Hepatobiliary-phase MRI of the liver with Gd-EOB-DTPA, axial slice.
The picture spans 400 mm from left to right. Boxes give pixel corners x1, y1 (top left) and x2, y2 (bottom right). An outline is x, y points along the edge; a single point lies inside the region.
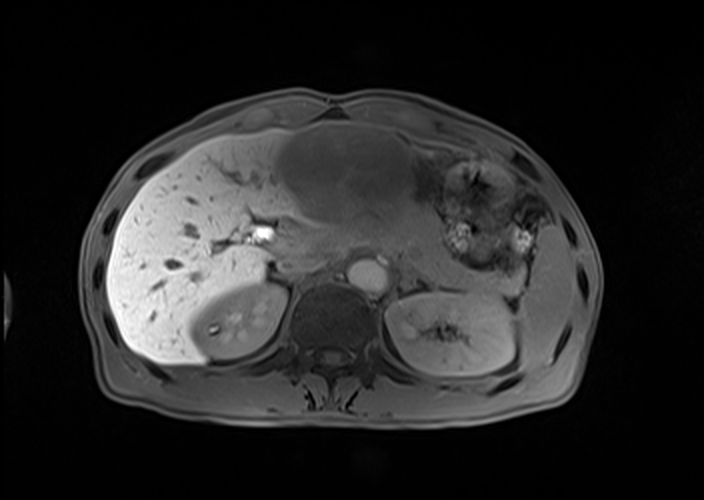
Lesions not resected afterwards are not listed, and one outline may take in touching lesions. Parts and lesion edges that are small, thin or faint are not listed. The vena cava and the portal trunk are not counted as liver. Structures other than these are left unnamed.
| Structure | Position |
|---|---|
| liver | outline 320,120 385,126 417,154 417,197 405,200 397,221 328,229 304,225 283,211 275,217 250,211 243,243 267,250 269,265 265,277 212,297 191,318 189,337 207,358 205,365 162,365 126,345 110,313 106,270 114,234 134,194 214,136 301,128 |
| spleen | outline 542,228 557,228 563,240 565,295 561,319 557,320 555,329 549,332 545,345 537,353 528,355 524,353 522,339 522,300 530,291 536,271 |
| right paraspinal musculature | outline 280,368 291,368 298,376 317,378 323,386 323,399 312,403 310,392 304,391 307,411 303,413 228,409 182,399 168,385 192,376 259,376 |
| left paraspinal musculature | outline 370,374 416,388 448,392 479,390 483,392 483,399 467,409 423,415 395,411 364,413 348,407 353,395 341,403 334,399 336,380 |
| focal liver lesion | outline 324,124 357,124 399,134 417,154 417,163 413,164 413,171 417,172 417,197 394,199 377,209 354,213 337,227 327,221 306,217 298,202 290,197 274,164 290,138 297,138; longest diameter 84 mm here; hypointense relative to the liver |